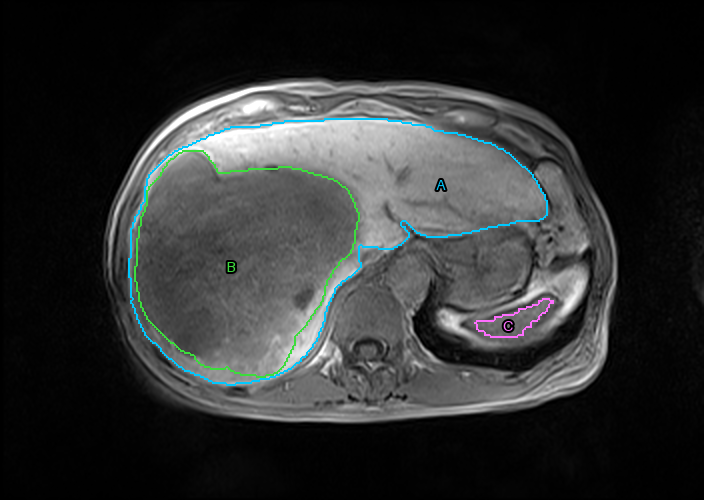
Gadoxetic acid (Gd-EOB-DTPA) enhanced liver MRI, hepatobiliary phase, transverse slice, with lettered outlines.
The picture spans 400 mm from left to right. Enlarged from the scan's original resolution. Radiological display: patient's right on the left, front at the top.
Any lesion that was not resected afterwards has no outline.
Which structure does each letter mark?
A: liver
B: hepatic lesion (later resected)
C: spleen